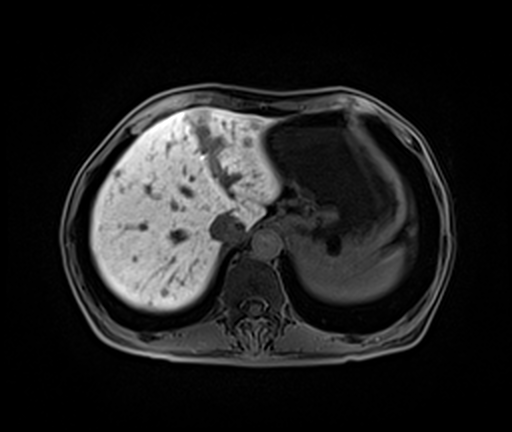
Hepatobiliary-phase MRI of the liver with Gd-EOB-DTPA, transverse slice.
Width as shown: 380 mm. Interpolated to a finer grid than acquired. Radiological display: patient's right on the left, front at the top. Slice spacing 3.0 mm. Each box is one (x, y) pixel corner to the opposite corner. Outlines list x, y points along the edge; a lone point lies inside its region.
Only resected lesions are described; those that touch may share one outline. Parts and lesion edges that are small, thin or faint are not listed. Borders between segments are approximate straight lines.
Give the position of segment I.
(226, 198) to (267, 231).
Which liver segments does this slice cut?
Segments I, II, IV, VII and VIII.
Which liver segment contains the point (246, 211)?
Segment I.
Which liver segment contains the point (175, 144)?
Segment IV.
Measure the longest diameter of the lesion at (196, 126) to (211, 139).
About 12 mm.
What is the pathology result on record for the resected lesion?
Hepatic metastasis.